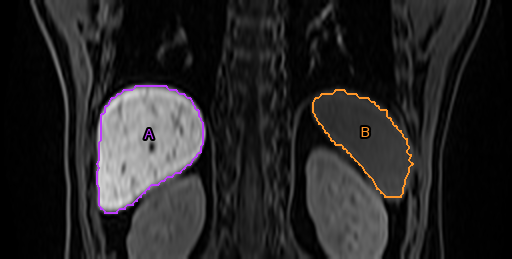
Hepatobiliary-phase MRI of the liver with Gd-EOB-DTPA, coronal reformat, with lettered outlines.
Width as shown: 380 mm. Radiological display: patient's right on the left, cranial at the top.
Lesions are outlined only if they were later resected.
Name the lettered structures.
A: liver
B: spleen